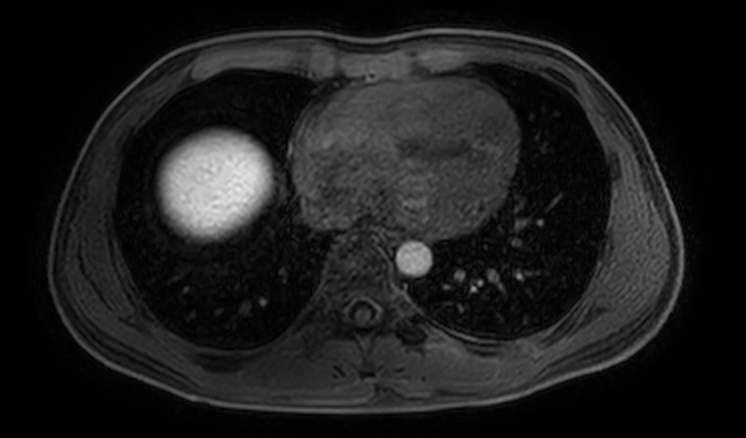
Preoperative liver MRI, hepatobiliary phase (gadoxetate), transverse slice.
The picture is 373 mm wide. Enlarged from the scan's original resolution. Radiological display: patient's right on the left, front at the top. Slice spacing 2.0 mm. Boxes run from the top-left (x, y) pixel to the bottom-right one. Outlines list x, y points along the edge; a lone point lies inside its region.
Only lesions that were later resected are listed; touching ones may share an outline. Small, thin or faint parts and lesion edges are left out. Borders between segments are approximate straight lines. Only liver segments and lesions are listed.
Findings:
- Segment 4: outline 220,130 237,134 259,148 271,168 273,183 267,177 262,177 259,173 252,171 251,167 248,169 239,161 222,153 221,149 214,149 203,139 196,137 198,134 209,134
- Segment 8: outline 194,136 275,184 265,205 251,219 207,239 174,235 154,195 162,156